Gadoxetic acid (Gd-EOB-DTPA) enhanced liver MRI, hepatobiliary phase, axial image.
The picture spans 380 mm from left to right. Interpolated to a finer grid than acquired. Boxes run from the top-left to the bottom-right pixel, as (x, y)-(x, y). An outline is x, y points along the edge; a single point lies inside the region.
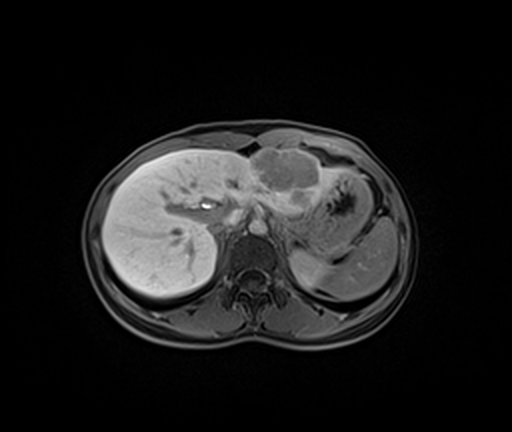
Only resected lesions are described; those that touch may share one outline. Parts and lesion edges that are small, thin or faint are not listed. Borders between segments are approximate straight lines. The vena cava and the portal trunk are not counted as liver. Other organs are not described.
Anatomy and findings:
- Liver: outline (268, 144) (311, 152) (322, 168) (337, 170) (337, 175) (307, 207) (295, 211) (278, 211) (233, 193) (221, 199) (200, 197) (193, 207) (172, 205) (174, 214) (203, 224) (215, 244) (211, 275) (191, 289) (150, 295) (118, 275) (104, 247) (104, 222) (116, 190) (130, 174) (180, 150) (223, 150) (251, 158)
- Spleen: outline (382, 216) (389, 216) (393, 220) (397, 246) (397, 259) (385, 281) (377, 289) (355, 297) (340, 297) (329, 291) (322, 291) (318, 287) (320, 276) (341, 266) (350, 254) (362, 245) (364, 238) (374, 229)
- Focal liver lesion: outline (260, 150) (303, 150) (319, 160) (321, 181) (313, 201) (307, 207) (296, 207) (285, 199) (276, 197) (264, 185) (260, 176) (252, 171) (250, 160); located in Couinaud segment III; measuring 56 mm on this slice